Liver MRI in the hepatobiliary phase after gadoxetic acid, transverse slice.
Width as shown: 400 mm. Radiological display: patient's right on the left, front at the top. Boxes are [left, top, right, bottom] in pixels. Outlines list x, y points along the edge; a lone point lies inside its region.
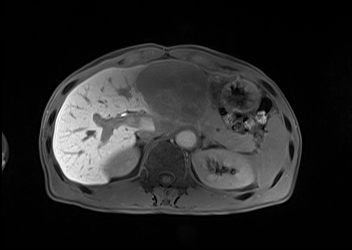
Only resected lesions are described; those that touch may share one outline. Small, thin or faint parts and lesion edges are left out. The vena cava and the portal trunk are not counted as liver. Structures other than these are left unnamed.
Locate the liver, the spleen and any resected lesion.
The liver occupies [52, 59, 210, 184]. The spleen is seen at [255, 115, 282, 184]. The liver lesion occupies [135, 61, 210, 125], measuring 96 mm on this slice, hypointense to the surrounding liver.